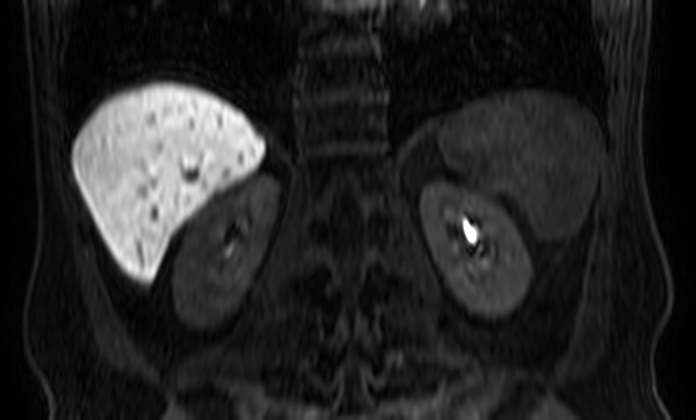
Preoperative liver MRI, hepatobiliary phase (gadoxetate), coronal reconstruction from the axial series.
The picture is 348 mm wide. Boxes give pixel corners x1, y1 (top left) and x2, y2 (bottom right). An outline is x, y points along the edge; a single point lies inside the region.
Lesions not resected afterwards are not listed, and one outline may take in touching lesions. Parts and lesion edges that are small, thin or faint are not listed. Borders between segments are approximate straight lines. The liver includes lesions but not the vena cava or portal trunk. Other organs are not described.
The liver is seen at outline 131,84 196,84 242,112 255,129 251,134 265,141 261,149 263,158 250,175 209,195 205,206 193,211 191,218 171,233 146,291 140,283 126,278 124,269 104,246 106,241 94,222 94,209 86,206 70,158 78,138 76,133 90,113 111,96 128,92. The spleen lies at outline 493,92 560,96 593,133 599,149 591,165 595,178 583,218 566,239 537,235 520,202 520,165 532,162 526,155 483,151 481,170 467,175 449,167 440,150 446,117.
This slice passes through no resected lesion.